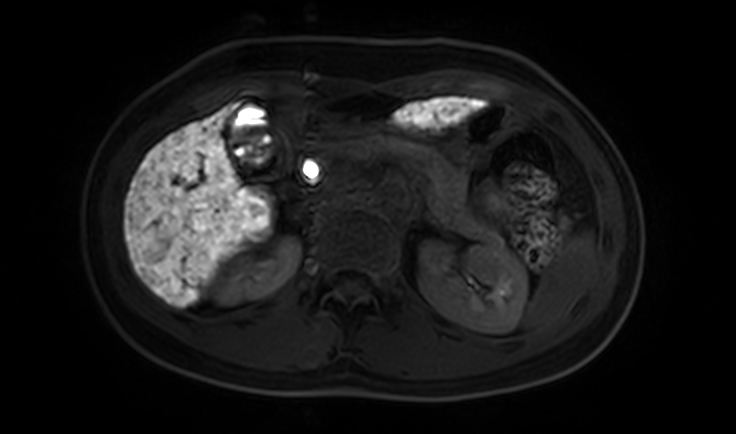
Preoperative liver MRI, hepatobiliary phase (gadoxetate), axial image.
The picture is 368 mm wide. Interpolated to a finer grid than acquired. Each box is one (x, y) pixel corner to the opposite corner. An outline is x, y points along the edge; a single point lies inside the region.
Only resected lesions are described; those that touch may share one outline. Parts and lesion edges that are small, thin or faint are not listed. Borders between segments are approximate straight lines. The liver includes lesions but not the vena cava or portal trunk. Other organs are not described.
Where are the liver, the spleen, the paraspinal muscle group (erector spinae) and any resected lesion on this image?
The liver lies at outline 236,102 225,118 223,151 231,173 249,192 245,195 261,202 265,231 224,255 211,277 195,292 193,305 176,311 146,289 132,265 122,231 124,202 132,178 152,148 and outline 452,96 469,96 470,98 477,98 485,102 485,105 478,105 454,117 441,129 436,129 435,127 424,127 420,129 409,123 390,121 392,116 402,106 410,102 417,102 418,100 435,100 436,98 451,98. The spleen lies at outline 582,232 593,236 591,267 583,285 559,313 550,315 549,319 544,319 535,327 528,327 524,323 524,314 532,303 532,296 536,295 538,284 542,283 548,268 560,259 562,250. The right paraspinal muscle group (erector spinae) is seen at outline 290,292 307,298 312,312 337,318 341,335 329,352 327,363 293,371 246,369 224,361 202,345 200,334 204,328 249,328 267,318. The left paraspinal muscle group (erector spinae) occupies outline 402,306 419,306 448,340 497,352 499,363 441,373 376,369 364,357 360,332 370,318 381,318 397,328.
This slice passes through no resected lesion.